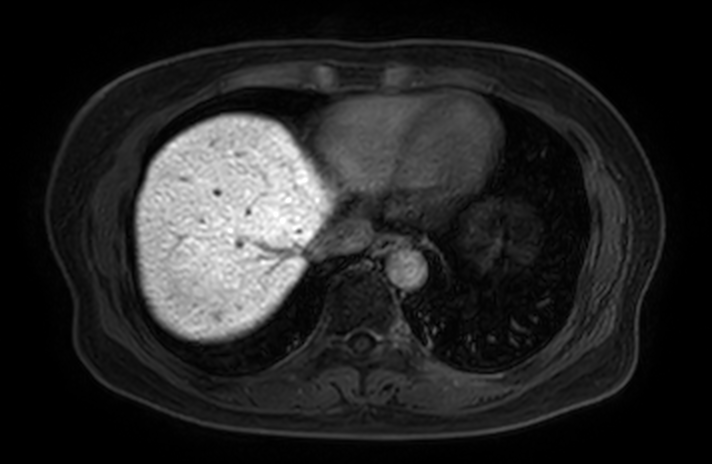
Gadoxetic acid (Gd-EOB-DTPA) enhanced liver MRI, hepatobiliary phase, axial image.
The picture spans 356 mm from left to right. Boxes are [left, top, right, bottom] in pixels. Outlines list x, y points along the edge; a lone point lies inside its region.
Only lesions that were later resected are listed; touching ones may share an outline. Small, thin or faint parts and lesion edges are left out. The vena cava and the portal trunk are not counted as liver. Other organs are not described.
The liver is seen at outline 222,116 253,116 279,124 317,176 327,198 327,209 319,227 297,250 303,260 297,279 267,315 233,335 202,339 182,335 158,319 142,285 136,218 138,200 156,156 184,132.
No resected lesion lies on this slice.